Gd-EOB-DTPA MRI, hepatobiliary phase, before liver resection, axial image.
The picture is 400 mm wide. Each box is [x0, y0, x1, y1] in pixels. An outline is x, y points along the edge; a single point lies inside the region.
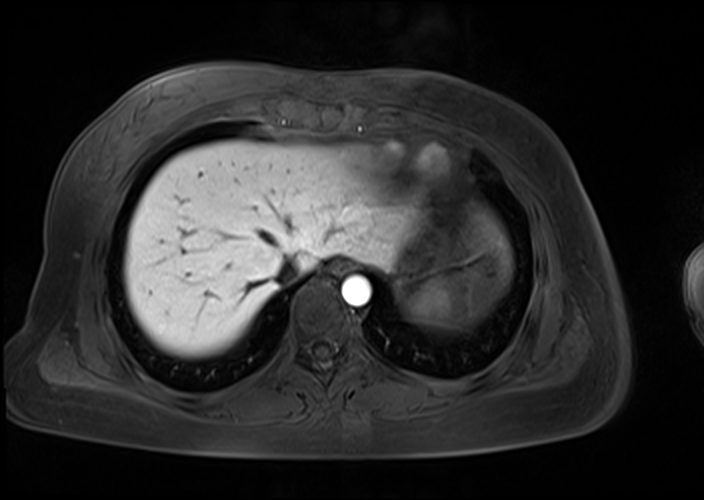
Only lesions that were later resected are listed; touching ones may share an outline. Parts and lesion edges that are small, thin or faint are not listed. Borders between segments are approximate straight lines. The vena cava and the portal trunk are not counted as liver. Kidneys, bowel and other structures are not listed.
Liver: [126, 142, 419, 355]. The spleen occupies [430, 264, 495, 323].
This slice passes through no resected lesion.